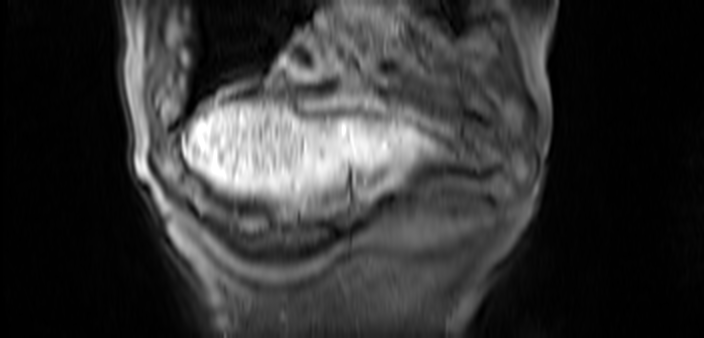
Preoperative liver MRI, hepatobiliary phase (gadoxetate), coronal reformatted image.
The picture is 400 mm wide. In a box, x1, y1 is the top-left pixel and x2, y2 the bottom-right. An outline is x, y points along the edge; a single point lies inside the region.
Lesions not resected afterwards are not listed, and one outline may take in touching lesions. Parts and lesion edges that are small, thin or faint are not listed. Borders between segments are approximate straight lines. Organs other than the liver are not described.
Couinaud segment II: outline 336,127 360,127 363,132 420,132 421,141 423,143 441,143 441,146 339,147 338,143 342,143 344,138 342,136 332,136 332,133 336,130. Couinaud segment III occupies outline 337,147 442,147 451,151 435,152 433,157 407,157 404,168 391,163 379,170 386,179 357,184 350,178 354,170 346,168 340,157 332,157 332,148. Couinaud segment IV: outline 257,100 303,132 333,138 336,147 317,151 345,165 347,183 335,186 340,200 328,200 322,210 277,210 220,189 222,175 206,167 202,133 214,130 217,106. Couinaud segment VIII: outline 207,111 213,130 203,131 201,141 207,149 205,167 213,174 221,175 219,189 213,189 207,179 201,179 189,168 180,151 186,146 192,130 190,122.